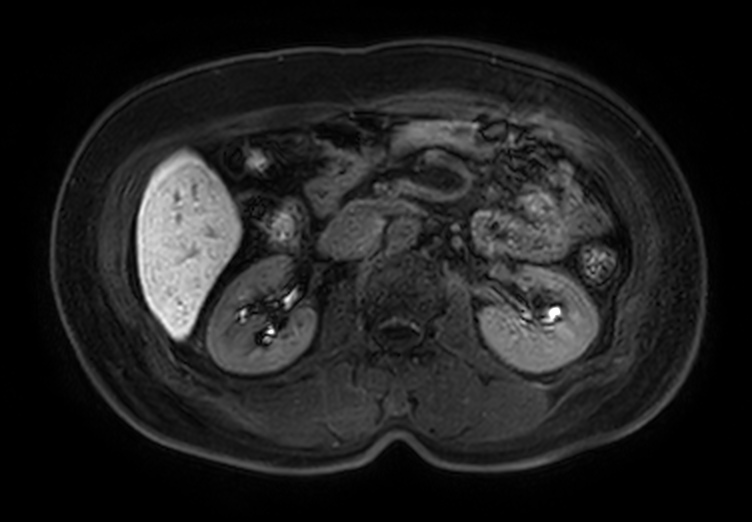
Liver MRI in the hepatobiliary phase after gadoxetic acid, axial image.
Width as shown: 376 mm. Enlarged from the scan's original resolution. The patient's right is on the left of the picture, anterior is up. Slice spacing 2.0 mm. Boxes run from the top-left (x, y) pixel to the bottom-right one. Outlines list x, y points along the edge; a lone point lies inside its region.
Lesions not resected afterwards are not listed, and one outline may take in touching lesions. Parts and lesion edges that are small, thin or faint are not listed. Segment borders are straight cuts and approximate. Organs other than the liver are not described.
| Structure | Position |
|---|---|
| S5 | outline 180,156 199,160 215,174 239,222 235,249 209,289 142,285 140,279 140,206 152,176 |
| S6 | outline 142,286 201,288 207,293 189,331 181,337 174,337 152,311 |
This slice passes through no resected lesion.